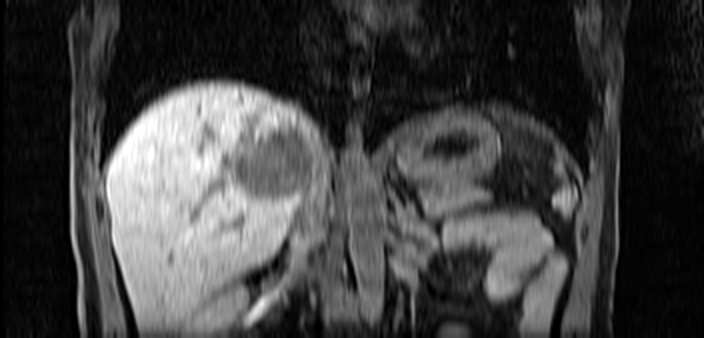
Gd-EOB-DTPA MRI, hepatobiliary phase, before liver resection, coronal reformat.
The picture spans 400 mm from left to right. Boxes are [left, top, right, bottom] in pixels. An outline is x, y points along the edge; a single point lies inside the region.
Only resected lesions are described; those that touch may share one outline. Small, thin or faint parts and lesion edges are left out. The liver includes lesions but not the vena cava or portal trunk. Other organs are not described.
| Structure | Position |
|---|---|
| liver | outline 197,79 232,79 235,85 260,90 279,106 294,111 305,122 307,135 321,143 329,157 326,163 307,170 311,178 307,188 299,191 301,204 289,217 275,252 213,289 177,328 175,337 138,337 134,307 112,236 110,165 116,149 149,106 156,106 175,90 194,85 |
| liver lesion | outline 279,121 299,122 303,135 309,138 307,146 317,154 315,167 307,170 309,178 290,200 249,200 242,189 232,188 230,170 236,162 232,143 239,132 270,132; longest diameter 53 mm here; darker than the surrounding parenchyma |